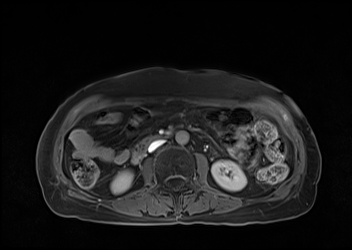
Preoperative liver MRI, hepatobiliary phase (gadoxetate), axial slice.
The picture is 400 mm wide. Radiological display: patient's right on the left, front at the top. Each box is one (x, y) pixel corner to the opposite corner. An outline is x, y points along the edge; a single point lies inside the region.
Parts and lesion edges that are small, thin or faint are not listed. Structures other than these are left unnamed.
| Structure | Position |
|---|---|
| right back muscle group (paraspinal) | (113, 195) to (171, 215) |
| left back muscle group (paraspinal) | (183, 193) to (239, 213) |